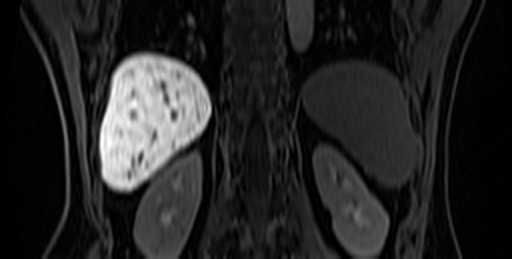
Liver MRI in the hepatobiliary phase after gadoxetic acid, coronal reconstruction from the axial series.
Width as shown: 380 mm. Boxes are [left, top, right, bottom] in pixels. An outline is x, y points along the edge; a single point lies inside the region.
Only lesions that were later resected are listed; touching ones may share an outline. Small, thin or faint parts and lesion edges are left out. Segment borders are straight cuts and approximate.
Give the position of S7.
Outline 138,53 153,53 155,57 169,57 171,61 187,65 197,74 209,98 209,112 106,112 116,69 122,61 126,61 128,57 136,57.
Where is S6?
Outline 106,113 209,113 209,116 201,132 182,149 176,149 144,181 135,185 133,189 112,189 102,176 100,156 100,130.
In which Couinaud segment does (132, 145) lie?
S6.
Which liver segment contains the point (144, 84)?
S7.
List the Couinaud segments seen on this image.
S6 and S7.